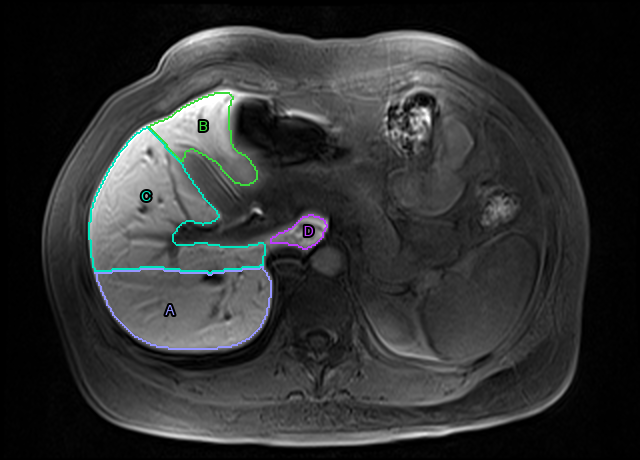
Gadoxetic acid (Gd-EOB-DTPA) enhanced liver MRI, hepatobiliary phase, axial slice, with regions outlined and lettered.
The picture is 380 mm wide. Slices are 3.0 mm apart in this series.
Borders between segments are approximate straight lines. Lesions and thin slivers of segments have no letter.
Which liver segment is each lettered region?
A: segment VI (right posterior section, inferior)
B: segment IV (left medial section)
C: segment V (right anterior section, inferior)
D: segment I (caudate lobe)